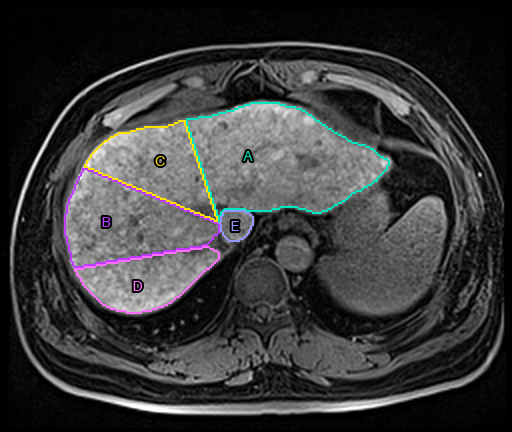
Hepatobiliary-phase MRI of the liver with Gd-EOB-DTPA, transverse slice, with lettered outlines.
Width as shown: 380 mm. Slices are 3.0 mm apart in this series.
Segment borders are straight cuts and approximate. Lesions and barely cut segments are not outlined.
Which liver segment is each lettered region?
A: S2
B: S8
C: S4
D: S7
E: S1